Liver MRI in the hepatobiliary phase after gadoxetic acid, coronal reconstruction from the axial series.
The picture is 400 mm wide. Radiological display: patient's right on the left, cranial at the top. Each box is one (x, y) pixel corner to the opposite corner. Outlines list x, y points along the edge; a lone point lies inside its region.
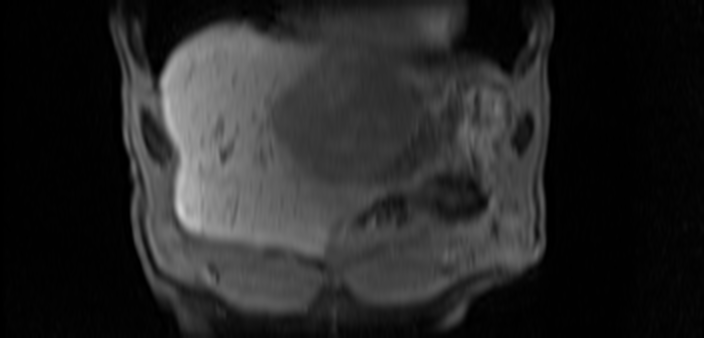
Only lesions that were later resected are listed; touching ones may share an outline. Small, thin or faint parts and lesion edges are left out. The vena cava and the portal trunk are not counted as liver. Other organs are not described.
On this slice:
- Liver: outline 223,21 248,21 287,48 394,58 399,69 411,70 415,90 433,96 421,101 423,125 381,180 385,194 366,210 345,210 329,221 325,252 229,242 202,231 191,237 176,215 182,149 168,141 160,75 187,37 202,37
- Hepatic lesion: outline 321,53 394,58 395,67 425,96 417,112 413,141 398,163 381,170 384,179 317,184 315,179 304,178 274,135 270,112 280,85 288,85 301,69 316,63; 88 mm across on this slice; hypointense to the surrounding liver